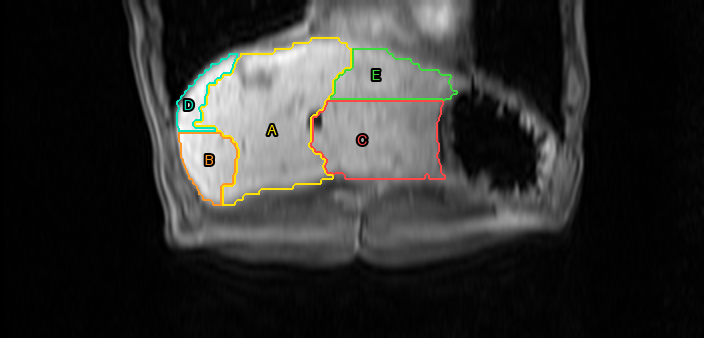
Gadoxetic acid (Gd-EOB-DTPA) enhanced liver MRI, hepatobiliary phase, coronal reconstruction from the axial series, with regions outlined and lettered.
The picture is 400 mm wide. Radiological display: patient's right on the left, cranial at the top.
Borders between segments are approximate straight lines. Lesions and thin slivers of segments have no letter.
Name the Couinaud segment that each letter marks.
A: segment IV (left medial section)
B: segment V (right anterior section, inferior)
C: segment III (left lateral section, inferior)
D: segment VIII (right anterior section, superior)
E: segment II (left lateral section, superior)